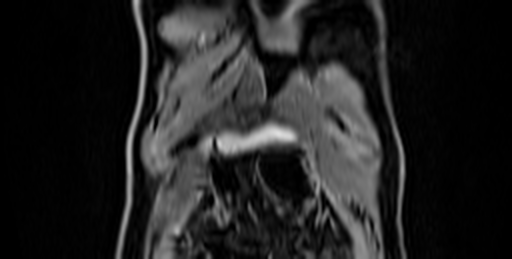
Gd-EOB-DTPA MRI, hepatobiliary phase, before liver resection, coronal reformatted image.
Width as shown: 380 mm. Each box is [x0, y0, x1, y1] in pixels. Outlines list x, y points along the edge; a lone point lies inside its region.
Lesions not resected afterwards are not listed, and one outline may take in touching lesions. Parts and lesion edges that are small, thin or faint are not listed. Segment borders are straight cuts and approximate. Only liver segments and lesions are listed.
Segment III occupies outline 263,121 290,121 291,124 287,124 285,128 297,134 293,144 256,145 254,149 232,153 230,157 218,152 218,130 225,130 226,133 228,130 266,130 268,126 262,124.
No resected lesion lies on this slice.